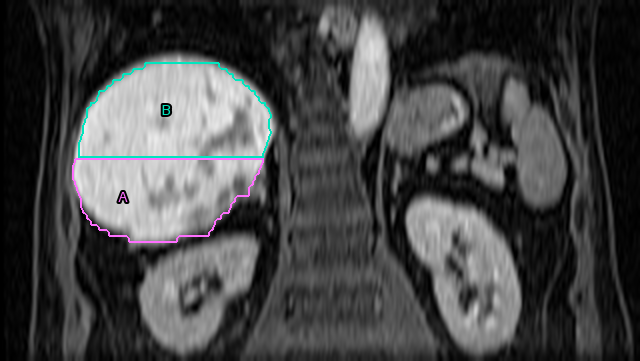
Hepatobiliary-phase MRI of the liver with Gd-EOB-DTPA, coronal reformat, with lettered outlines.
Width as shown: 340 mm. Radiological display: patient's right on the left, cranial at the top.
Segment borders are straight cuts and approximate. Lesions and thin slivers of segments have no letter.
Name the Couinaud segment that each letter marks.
A: segment VI
B: segment VII